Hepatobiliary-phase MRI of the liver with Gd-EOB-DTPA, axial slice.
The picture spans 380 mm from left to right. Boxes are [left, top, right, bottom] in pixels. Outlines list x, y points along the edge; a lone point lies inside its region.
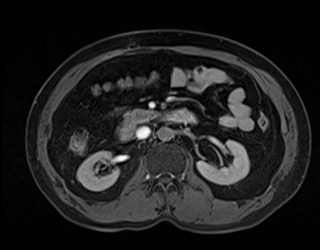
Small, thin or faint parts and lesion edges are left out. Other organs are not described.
The right paraspinal muscle group lies at [87, 188, 163, 221]. The left paraspinal muscle group is seen at [168, 186, 240, 223].